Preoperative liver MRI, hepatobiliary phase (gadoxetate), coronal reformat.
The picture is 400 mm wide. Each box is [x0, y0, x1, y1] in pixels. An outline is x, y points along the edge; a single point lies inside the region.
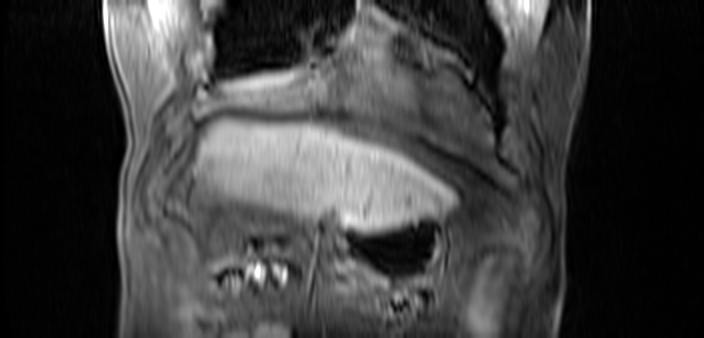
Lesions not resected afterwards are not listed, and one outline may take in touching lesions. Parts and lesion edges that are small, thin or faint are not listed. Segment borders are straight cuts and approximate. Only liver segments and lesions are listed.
S2: [346, 143, 429, 179]. S3 lies at [334, 179, 453, 237]. S4 is seen at outline 249,121 255,127 324,127 361,143 345,178 339,180 330,210 322,216 295,216 292,210 273,210 248,199. S5 lies at [192, 180, 247, 200]. S8: [194, 116, 247, 179].
This slice passes through no resected lesion.